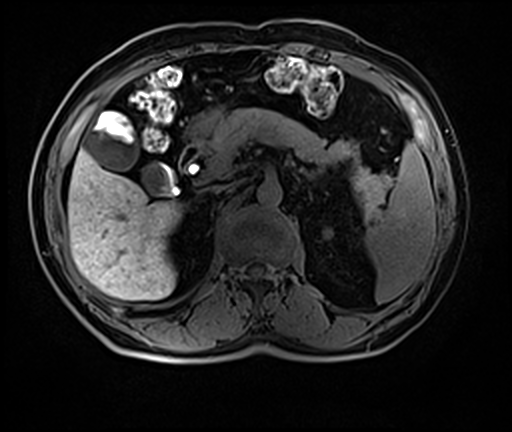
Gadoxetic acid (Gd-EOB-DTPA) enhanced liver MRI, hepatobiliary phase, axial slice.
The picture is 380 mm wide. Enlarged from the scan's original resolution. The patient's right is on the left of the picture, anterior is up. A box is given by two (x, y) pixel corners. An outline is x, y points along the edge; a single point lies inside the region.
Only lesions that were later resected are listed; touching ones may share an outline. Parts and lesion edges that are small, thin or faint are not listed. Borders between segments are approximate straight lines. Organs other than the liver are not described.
{"segment 5": "outline (80, 150) (87, 152) (102, 170) (127, 178) (139, 186) (150, 204) (175, 204) (177, 217) (70, 235) (68, 194) (72, 170)", "segment 6": "outline (172, 218) (175, 218) (175, 223) (165, 236) (163, 251) (167, 263) (173, 270) (175, 281) (173, 289) (165, 297) (122, 299) (110, 295) (96, 287) (78, 269) (74, 261) (70, 236) (153, 224)"}
This slice passes through no resected lesion.